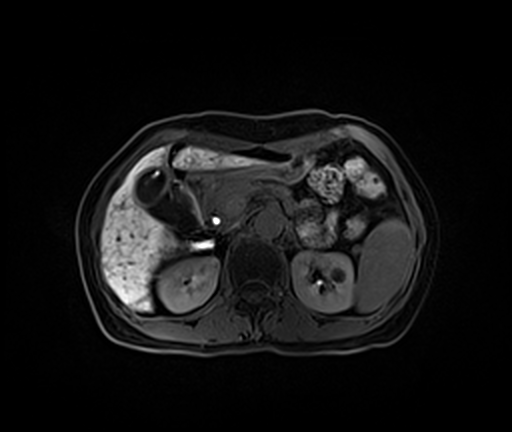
Hepatobiliary-phase MRI of the liver with Gd-EOB-DTPA, axial slice.
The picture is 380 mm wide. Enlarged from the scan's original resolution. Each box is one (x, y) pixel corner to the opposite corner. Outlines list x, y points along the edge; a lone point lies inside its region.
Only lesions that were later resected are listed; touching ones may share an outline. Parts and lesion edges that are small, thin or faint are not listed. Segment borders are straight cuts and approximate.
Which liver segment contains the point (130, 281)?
Segment VI (right posterior section, inferior).
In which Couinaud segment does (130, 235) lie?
Segment V (right anterior section, inferior).
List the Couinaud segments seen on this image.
Segments III, IV, V and VI.
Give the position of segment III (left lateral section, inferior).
Outline 188,148 207,150 220,156 243,156 255,161 237,167 174,167 172,162 176,154.
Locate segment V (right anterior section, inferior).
Outline 128,178 131,178 131,201 163,226 169,236 169,243 157,250 157,261 104,265 102,230 106,212 114,194.